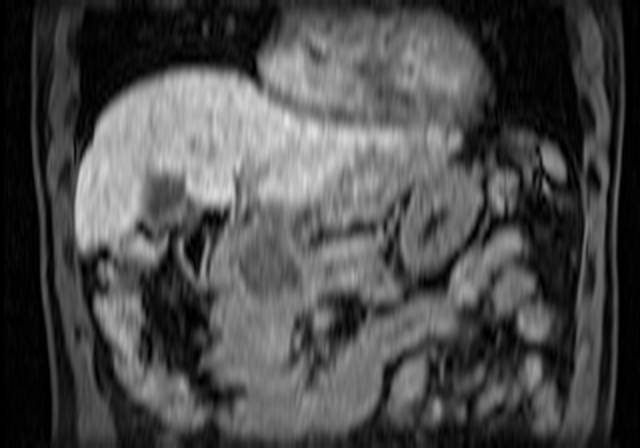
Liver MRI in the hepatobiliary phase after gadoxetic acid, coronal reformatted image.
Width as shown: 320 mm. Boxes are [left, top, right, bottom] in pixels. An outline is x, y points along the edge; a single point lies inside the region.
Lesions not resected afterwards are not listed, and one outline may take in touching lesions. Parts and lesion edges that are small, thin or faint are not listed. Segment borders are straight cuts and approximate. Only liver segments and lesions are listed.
Segment 2 is seen at (309, 150). Segment 3 lies at (292, 214). Segment 4: (230, 127). Segment 5 is seen at (100, 213). Segment 8 is seen at (138, 137). Liver lesion: outline 367,126 452,126 455,152 387,195 372,223 307,230 305,252 337,257 307,260 323,271 290,307 251,300 238,267 216,253 250,243 259,189 310,189 333,161 396,138 and box [234, 161, 281, 181], in segment 3 with extension into segment 2, 135 mm across on this slice (largest piece), hypointense to the surrounding liver.